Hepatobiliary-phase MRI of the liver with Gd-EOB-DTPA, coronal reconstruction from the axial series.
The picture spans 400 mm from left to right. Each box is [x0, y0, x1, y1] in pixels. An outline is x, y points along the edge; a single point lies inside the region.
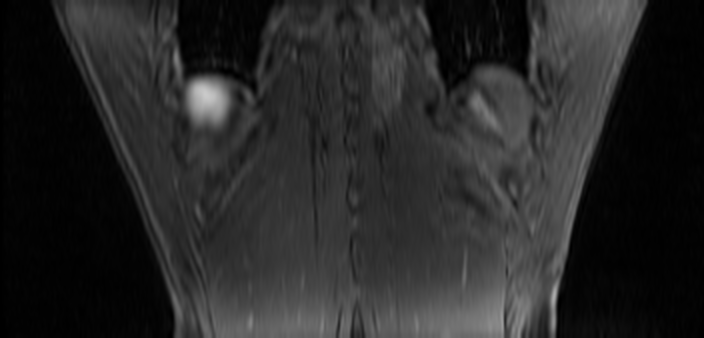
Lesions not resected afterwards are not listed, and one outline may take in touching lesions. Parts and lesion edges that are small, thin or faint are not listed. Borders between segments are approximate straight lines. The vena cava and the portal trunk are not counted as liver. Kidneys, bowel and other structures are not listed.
The liver occupies outline 199,79 224,79 225,88 233,91 232,94 225,96 227,100 231,101 231,104 224,115 194,114 192,109 194,96 189,94 188,91 196,88. The spleen occupies outline 483,74 512,74 517,88 525,91 525,104 517,105 514,110 509,110 506,105 499,105 490,85 482,77.
No lesion that was later resected is cut by this slice.